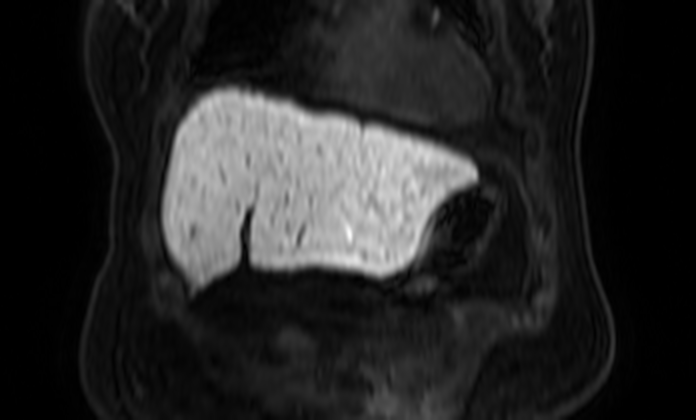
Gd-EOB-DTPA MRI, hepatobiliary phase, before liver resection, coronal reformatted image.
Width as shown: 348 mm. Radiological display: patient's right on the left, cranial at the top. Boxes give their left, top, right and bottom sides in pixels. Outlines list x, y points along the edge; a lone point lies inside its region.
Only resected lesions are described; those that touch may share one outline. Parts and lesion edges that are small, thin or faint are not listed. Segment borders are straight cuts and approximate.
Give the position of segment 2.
Outline (310, 116) (344, 116) (359, 128) (378, 124) (391, 132) (446, 148) (463, 159) (283, 159) (284, 149) (312, 122).
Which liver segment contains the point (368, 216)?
Segment 3.
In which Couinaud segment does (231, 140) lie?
Segment 4.
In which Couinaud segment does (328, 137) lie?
Segment 2.
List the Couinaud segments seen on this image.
Segments 2, 3 and 4.